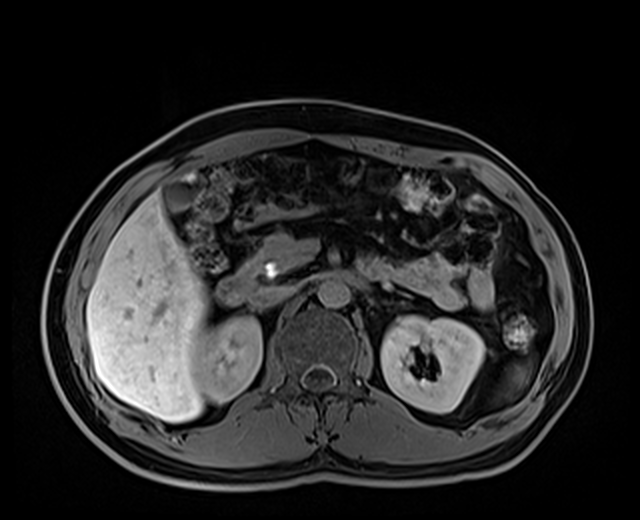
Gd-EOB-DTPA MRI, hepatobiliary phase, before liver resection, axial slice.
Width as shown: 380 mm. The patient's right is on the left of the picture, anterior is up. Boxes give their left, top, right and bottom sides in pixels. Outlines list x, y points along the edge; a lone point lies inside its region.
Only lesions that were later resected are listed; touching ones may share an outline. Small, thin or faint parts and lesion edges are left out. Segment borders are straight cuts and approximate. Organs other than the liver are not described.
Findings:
- Segment 5: outline (146, 198) (161, 208) (161, 215) (175, 243) (199, 282) (201, 313) (88, 329) (88, 300) (108, 246)
- Segment 6: outline (192, 314) (201, 314) (189, 356) (191, 381) (201, 402) (197, 415) (181, 421) (162, 419) (124, 401) (102, 381) (94, 363) (88, 330)
This slice passes through no resected lesion.